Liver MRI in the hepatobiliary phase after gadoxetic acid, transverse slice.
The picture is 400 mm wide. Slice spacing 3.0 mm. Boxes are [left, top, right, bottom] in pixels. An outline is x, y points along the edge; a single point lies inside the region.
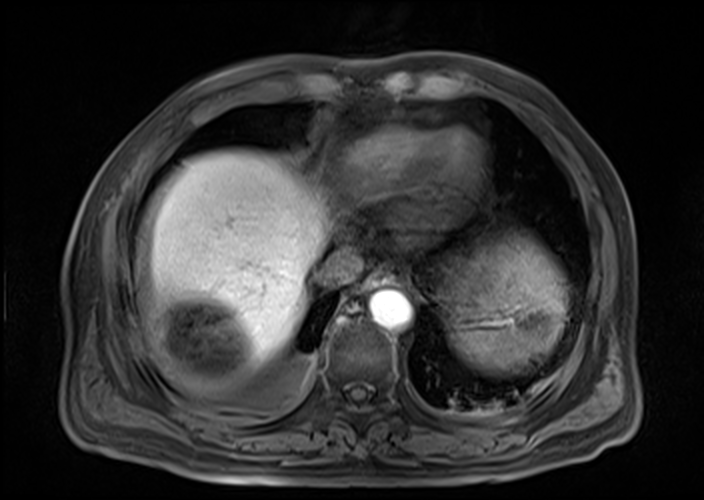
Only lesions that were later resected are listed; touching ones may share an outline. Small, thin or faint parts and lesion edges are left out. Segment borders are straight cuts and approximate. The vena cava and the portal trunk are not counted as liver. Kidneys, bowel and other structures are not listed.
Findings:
- Liver: [144, 152, 323, 397]
- Spleen: [462, 330, 531, 365]
- Liver lesion: [156, 288, 255, 379]; in S7; longest diameter 61 mm here; hypointense relative to the liver